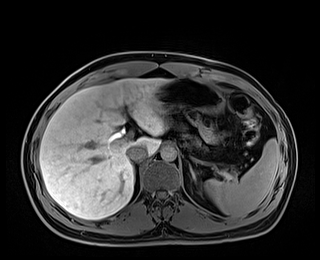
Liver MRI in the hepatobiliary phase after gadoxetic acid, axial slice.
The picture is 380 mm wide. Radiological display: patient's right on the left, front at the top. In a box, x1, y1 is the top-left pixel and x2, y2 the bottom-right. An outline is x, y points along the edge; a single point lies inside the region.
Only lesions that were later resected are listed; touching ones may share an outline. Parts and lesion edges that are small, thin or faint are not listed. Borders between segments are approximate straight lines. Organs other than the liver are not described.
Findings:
- Couinaud segment I: outline 143,136 154,137 160,140 160,143 157,149 152,154 149,154 147,149 142,145 130,145 129,144 130,143 135,141 140,137 142,137
- Couinaud segment III: outline 129,78 162,78 169,80 162,84 154,94 158,102 158,115 165,126 165,130 161,134 153,136 141,127 130,113 129,98 125,81 125,79
- Couinaud segment IV: outline 123,79 125,82 128,105 125,104 121,108 121,114 124,117 125,121 114,128 70,98 75,93 83,89 108,84
- Couinaud segment VII: outline 121,155 126,156 132,168 133,188 128,201 111,214 95,219 78,216 61,205 47,189 41,167
- Couinaud segment VIII: outline 69,98 96,118 111,127 114,132 129,145 125,151 125,154 41,166 40,148 46,128 56,111